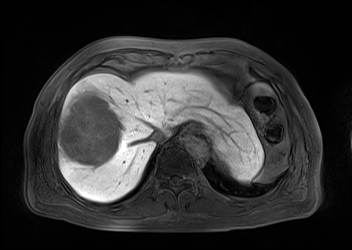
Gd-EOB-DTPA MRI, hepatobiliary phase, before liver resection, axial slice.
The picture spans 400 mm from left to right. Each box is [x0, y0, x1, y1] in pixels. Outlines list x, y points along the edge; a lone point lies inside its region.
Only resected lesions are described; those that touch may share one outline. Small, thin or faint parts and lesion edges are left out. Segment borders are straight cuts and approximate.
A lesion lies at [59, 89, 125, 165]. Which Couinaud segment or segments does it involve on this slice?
Segment VIII, extending into segment VII.
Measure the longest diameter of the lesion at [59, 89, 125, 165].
About 88 mm.
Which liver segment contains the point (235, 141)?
Segment II.
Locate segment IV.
Outline 154,72 200,75 167,125 162,125 159,127 152,127 76,84 84,78 95,74 111,74 126,82 132,82 143,75.
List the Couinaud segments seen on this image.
Segments I, II, IV, VII and VIII.
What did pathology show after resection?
Hepatocellular carcinoma.